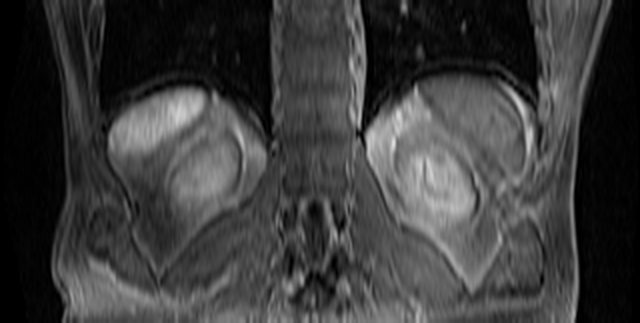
Gd-EOB-DTPA MRI, hepatobiliary phase, before liver resection, coronal reformat.
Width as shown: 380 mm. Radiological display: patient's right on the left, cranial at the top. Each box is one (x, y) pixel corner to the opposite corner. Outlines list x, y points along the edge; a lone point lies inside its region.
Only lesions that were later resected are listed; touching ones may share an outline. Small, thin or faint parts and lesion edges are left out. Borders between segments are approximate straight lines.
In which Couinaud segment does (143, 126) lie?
Couinaud segment VI.
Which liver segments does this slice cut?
Couinaud segments VI and VII.
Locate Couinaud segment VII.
Outline 165,91 200,91 203,99 201,105 142,105 143,101 162,96.
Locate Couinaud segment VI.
Outline 133,106 201,106 201,109 186,125 179,125 170,135 157,140 155,145 147,145 145,150 118,150 116,145 112,145 112,132 120,117.